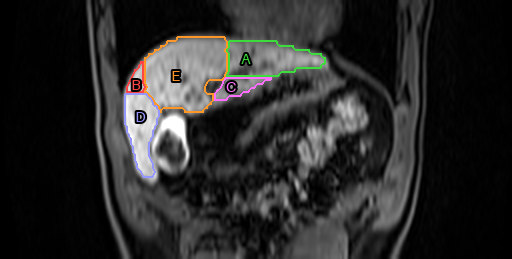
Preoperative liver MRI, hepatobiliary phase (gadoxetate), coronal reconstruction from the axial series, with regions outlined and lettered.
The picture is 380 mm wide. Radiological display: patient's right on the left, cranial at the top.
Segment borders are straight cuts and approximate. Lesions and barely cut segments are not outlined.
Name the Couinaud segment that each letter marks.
A: segment II
B: segment VIII
C: segment III
D: segment V
E: segment IV